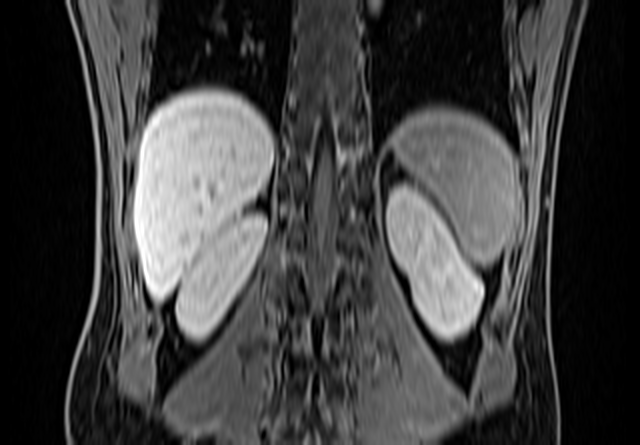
Gd-EOB-DTPA MRI, hepatobiliary phase, before liver resection, coronal reformat.
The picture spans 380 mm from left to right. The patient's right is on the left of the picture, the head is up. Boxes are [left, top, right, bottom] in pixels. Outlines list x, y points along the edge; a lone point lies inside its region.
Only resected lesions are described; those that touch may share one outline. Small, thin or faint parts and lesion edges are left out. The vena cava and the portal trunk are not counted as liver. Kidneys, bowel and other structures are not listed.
Liver: [132, 86, 273, 302]. The spleen occupies [396, 106, 513, 262].
No resected lesion lies on this slice.